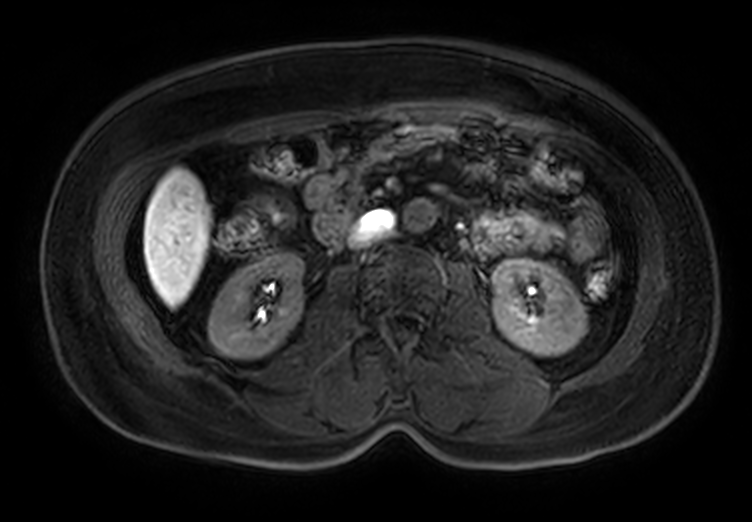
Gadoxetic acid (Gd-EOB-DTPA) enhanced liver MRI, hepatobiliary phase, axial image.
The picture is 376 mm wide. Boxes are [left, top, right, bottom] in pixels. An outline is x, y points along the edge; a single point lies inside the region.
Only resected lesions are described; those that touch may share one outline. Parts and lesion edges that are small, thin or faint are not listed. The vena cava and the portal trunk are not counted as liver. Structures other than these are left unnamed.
Anatomy and findings:
- Liver: outline 176,170 191,174 199,182 209,221 197,277 187,295 170,305 150,277 144,230 158,186
- Right back muscle group (paraspinal): outline 346,350 352,362 360,356 377,358 387,374 385,391 373,400 377,411 361,427 346,429 324,419 325,429 319,433 294,431 266,417 246,395 248,382 256,376 327,364 341,358
- Left back muscle group (paraspinal): outline 452,352 479,358 492,370 517,370 535,378 545,388 547,403 525,423 505,429 474,431 482,425 481,419 468,419 455,427 430,419 420,407 412,372 418,364 426,360 435,362
No resected lesion lies on this slice.